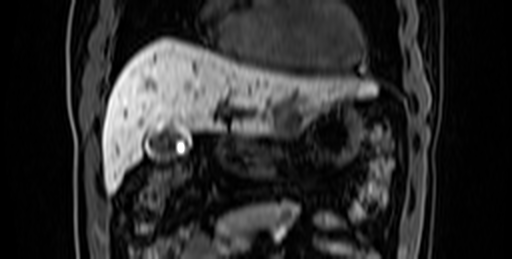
Gd-EOB-DTPA MRI, hepatobiliary phase, before liver resection, coronal reformatted image.
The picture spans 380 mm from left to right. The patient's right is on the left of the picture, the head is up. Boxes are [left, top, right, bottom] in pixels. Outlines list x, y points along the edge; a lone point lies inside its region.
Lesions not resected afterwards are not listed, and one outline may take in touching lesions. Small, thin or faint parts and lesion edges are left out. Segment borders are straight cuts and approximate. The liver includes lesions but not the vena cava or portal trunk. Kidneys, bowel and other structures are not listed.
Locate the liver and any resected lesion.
Liver: outline 159,36 174,36 251,69 328,73 329,81 364,77 376,81 381,91 374,96 341,96 292,141 281,141 269,133 233,133 231,129 228,133 201,133 184,124 151,124 141,138 141,160 123,171 115,193 110,193 104,189 106,163 100,140 110,90 130,57. The lesion lies at outline 291,93 296,93 297,99 303,102 297,106 297,112 303,114 305,124 292,141 281,141 279,137 270,136 270,130 274,128 274,110 266,106 275,105, in segment III, extending into segment II, measuring 38 mm on this slice, hypointense to the surrounding liver.